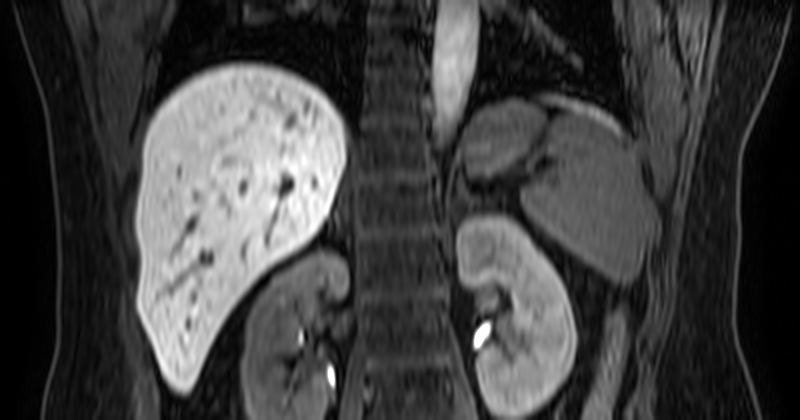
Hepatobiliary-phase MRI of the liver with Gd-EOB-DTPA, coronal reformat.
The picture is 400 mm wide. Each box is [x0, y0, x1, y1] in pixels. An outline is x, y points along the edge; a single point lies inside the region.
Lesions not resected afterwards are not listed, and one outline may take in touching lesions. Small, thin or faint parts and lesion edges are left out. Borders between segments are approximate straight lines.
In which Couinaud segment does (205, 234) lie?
Couinaud segment VI.
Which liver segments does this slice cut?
Couinaud segments II, VI and VII.
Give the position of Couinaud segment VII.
Outline 225,64 278,68 320,92 341,121 341,167 144,167 146,137 166,101 195,76.
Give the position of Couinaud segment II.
Outline 573,104 590,104 599,112 604,112 607,116 610,116 619,125 619,130 611,131 608,125 602,119 597,119 592,111 575,111 572,106.
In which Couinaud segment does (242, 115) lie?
Couinaud segment VII.